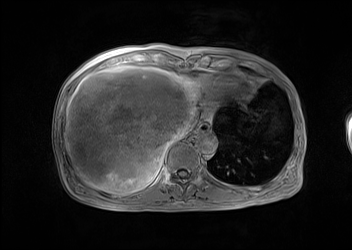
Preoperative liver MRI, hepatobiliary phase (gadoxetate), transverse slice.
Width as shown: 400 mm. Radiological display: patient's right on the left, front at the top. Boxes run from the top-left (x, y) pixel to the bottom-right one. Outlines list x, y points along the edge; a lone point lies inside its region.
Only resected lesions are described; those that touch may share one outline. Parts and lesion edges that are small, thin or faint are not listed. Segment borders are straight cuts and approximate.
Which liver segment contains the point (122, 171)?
Segment VII.
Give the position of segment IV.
Outline 125,63 138,65 141,67 161,68 188,80 196,90 194,112 189,125 186,127.
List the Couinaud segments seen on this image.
Segments IV, VII and VIII.
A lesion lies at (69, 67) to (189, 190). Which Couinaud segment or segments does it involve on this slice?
Segment VIII, extending into segments VII and IV.
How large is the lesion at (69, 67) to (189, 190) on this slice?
About 151 mm.
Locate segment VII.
Outline 171,139 173,139 173,141 166,149 156,175 144,187 126,194 117,194 90,183 78,172 70,156 70,155.